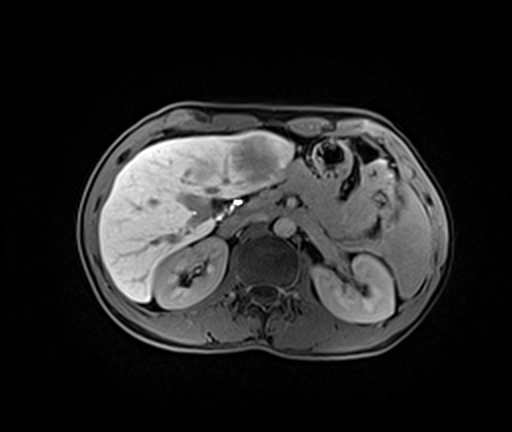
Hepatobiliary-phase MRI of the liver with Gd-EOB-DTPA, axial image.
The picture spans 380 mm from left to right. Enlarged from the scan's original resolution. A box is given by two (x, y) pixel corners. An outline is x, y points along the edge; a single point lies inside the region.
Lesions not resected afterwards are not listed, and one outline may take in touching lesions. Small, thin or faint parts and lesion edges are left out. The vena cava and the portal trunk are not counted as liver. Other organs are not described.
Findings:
- Liver: outline (252, 132) (273, 134) (291, 144) (293, 153) (281, 168) (279, 179) (233, 197) (226, 197) (215, 189) (205, 199) (188, 197) (185, 205) (193, 212) (191, 223) (211, 220) (213, 227) (205, 235) (168, 253) (155, 266) (147, 301) (128, 297) (112, 279) (100, 249) (102, 208) (110, 197) (116, 176) (142, 150) (160, 142) (198, 136) (241, 136)
- Spleen: outline (402, 182) (407, 182) (411, 186) (425, 206) (431, 228) (431, 253) (425, 270) (425, 279) (407, 297) (400, 293) (396, 270) (384, 259) (384, 236) (394, 229) (400, 215) (400, 204) (404, 201) (404, 196) (398, 189)
- Right paraspinal musculature: outline (212, 308) (225, 310) (233, 316) (234, 322) (238, 318) (259, 320) (259, 335) (257, 337) (244, 337) (237, 343) (222, 343) (217, 339) (194, 341) (162, 327) (156, 321) (156, 318) (203, 316)
- Left paraspinal musculature: outline (278, 314) (292, 324) (300, 318) (307, 320) (313, 316) (334, 326) (379, 328) (381, 331) (369, 341) (349, 349) (290, 349) (278, 347) (268, 333) (268, 326)
- Liver lesion: outline (252, 136) (265, 136) (273, 142) (277, 169) (269, 179) (248, 181) (238, 175) (232, 167) (234, 146) (240, 140); longest diameter 36 mm here; darker than the surrounding parenchyma